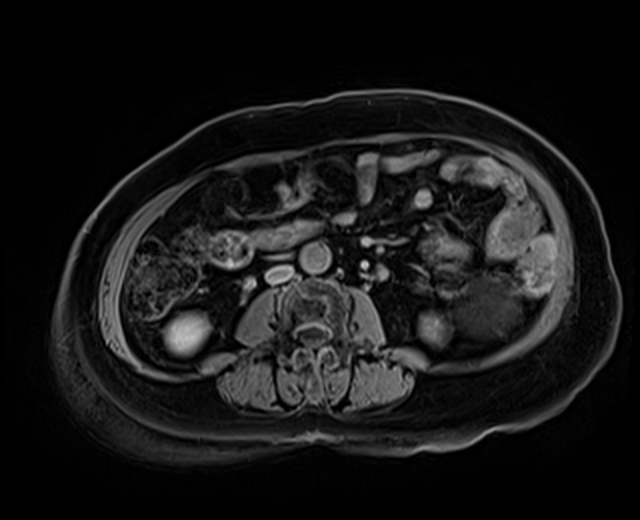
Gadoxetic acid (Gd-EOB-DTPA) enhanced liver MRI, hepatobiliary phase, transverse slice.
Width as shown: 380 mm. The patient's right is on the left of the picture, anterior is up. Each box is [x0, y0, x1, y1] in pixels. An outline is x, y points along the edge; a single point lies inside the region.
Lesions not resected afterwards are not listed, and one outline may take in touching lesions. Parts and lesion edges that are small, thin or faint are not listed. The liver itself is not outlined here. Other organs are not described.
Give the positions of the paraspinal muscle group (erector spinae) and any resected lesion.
The paraspinal muscle group (erector spinae) lies at [218, 362, 277, 411] and [276, 370, 301, 401] and [326, 360, 413, 409].